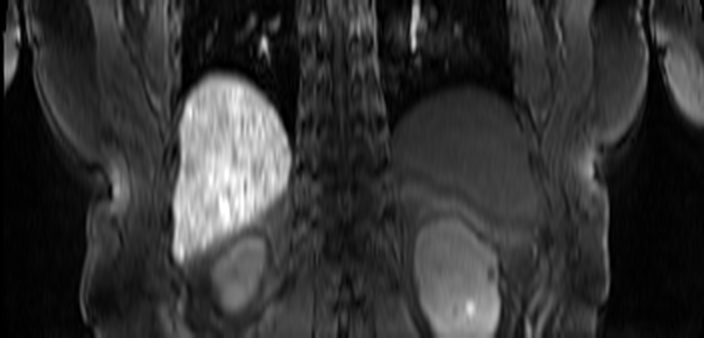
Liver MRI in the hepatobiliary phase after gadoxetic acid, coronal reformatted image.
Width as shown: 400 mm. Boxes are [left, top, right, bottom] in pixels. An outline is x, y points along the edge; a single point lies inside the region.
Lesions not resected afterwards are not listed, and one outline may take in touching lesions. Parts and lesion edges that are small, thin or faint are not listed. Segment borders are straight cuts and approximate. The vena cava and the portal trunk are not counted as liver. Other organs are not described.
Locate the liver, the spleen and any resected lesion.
The liver occupies outline 215,69 230,69 233,74 242,74 273,101 287,133 291,178 281,199 263,212 260,221 241,226 232,237 215,242 205,252 193,252 190,258 179,263 172,252 172,196 182,162 182,117 194,85. The spleen occupies outline 457,95 492,100 517,128 523,162 537,196 532,221 505,221 492,210 483,210 468,194 460,194 454,184 437,184 428,173 406,162 400,138 408,122 433,100 454,100.